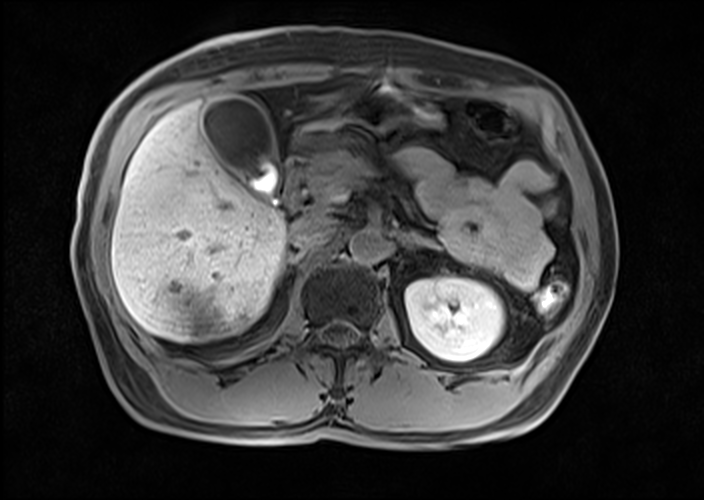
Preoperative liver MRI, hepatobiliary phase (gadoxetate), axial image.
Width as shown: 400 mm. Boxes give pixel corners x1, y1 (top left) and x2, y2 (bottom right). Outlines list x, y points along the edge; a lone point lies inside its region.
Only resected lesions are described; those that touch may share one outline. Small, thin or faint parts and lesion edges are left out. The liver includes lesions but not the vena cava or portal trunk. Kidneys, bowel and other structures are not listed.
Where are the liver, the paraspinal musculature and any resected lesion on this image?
The liver lies at outline 198,98 201,98 199,131 215,161 252,198 273,208 283,220 283,249 263,313 253,323 209,341 174,339 146,329 126,307 112,269 114,224 126,172 136,150 164,116. The right paraspinal musculature occupies outline 310,358 331,360 331,387 319,394 315,409 299,417 242,419 200,413 184,405 170,385 174,372 185,372 207,374 225,390 264,364 291,362 301,372. The left paraspinal musculature is seen at outline 356,360 367,368 372,384 384,366 395,362 431,376 450,392 464,384 507,384 509,395 493,411 469,421 431,427 362,425 346,413 354,401 346,368. The liver lesion is seen at outline 170,280 181,280 184,288 207,292 229,320 229,333 209,341 190,339 190,316 180,311 176,294 168,287, longest diameter 45 mm here, hypointense to the surrounding liver.